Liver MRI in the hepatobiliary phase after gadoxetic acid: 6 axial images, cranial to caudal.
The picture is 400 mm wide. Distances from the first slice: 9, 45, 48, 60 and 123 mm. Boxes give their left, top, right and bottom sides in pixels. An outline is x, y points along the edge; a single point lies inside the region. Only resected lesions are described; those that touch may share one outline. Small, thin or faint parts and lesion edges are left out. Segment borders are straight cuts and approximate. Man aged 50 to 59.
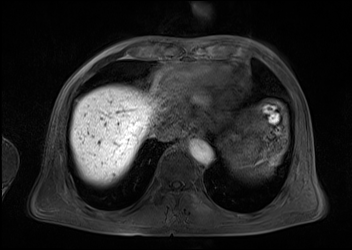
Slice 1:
Seen here: segments IV, VII and VIII.
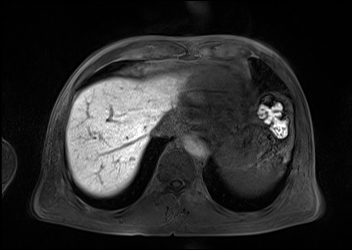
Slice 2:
Seen here: segments II, IV, VII and VIII. Lesion at left=177, top=68, right=235, bottom=121, located in segment II, measuring 75 mm on this slice, hypointense to the surrounding liver.
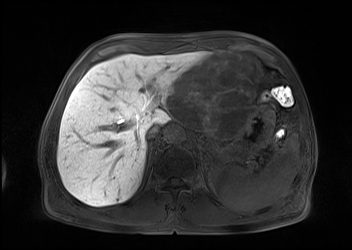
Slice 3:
Seen here: segments I, II, IV, VII and VIII. Lesion at left=163, top=51, right=253, bottom=139, lying in segment II, measuring 111 mm on this slice, darker than the surrounding parenchyma.
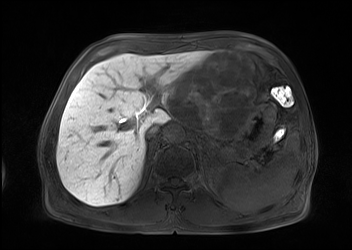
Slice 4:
Seen here: segments I, II, IV, VII and VIII. Lesion at left=163, top=50, right=255, bottom=138, located in segment II, measuring 112 mm on this slice, hypointense to the surrounding liver.
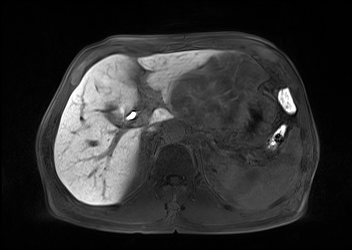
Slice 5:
Seen here: segments I, III, IV, V and VI. Lesion at left=169, top=50, right=267, bottom=134, in segment III, measuring 119 mm on this slice, darker than the surrounding parenchyma.
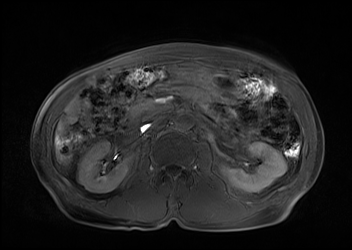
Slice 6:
Seen here: the liver.
Impression: lesion in segments II and III, up to 121 mm across; later resected. Histology of the resected specimen: hepatocellular carcinoma.